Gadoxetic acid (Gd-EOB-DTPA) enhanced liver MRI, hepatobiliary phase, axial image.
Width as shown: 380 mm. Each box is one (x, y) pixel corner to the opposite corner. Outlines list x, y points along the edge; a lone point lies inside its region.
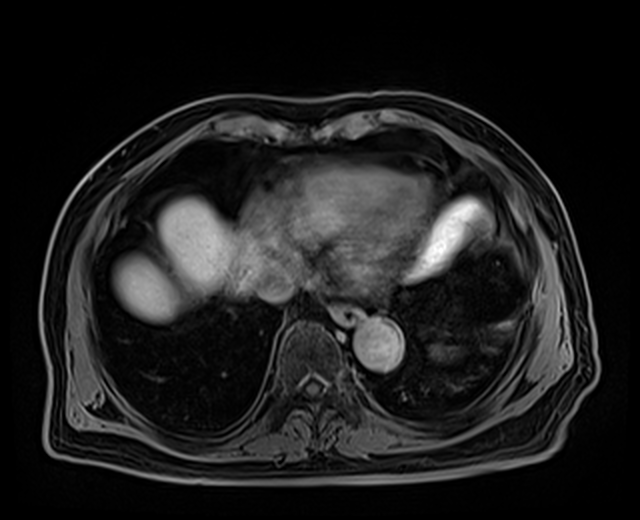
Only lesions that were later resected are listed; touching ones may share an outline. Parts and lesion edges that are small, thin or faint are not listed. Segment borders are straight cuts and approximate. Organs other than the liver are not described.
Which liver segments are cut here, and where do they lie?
S2 is seen at outline 456,196 473,196 481,200 493,214 495,225 478,225 467,236 457,259 447,269 417,283 404,283 402,280 424,247 442,206. S4 occupies outline 180,196 201,198 215,208 223,229 227,230 231,251 228,251 213,235 210,235 207,229 204,229 204,226 197,219 194,219 179,203 176,203 174,198 179,198. S8 occupies outline 172,200 231,252 231,263 221,277 213,281 206,281 203,285 184,283 181,299 167,317 148,317 136,311 120,291 116,268 132,252 160,247 162,240 156,231 156,220 160,210.
No resected lesion lies on this slice.